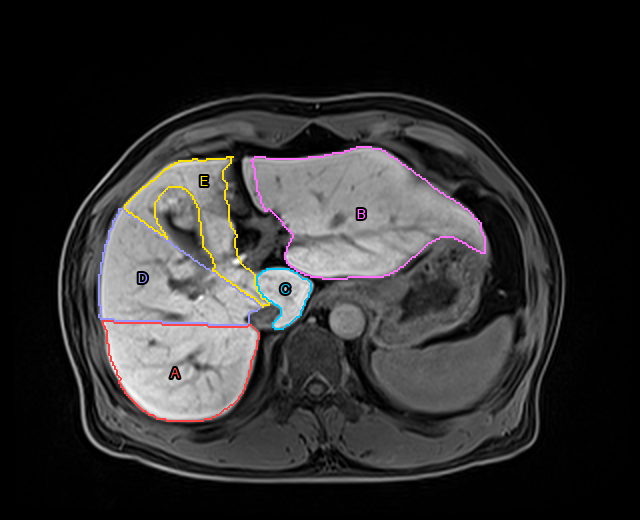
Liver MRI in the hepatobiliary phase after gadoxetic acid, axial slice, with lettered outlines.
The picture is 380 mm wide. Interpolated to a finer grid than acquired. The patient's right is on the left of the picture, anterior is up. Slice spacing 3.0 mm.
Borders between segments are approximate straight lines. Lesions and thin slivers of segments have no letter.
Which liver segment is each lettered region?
A: segment VII
B: segment III
C: segment I
D: segment VIII
E: segment IV